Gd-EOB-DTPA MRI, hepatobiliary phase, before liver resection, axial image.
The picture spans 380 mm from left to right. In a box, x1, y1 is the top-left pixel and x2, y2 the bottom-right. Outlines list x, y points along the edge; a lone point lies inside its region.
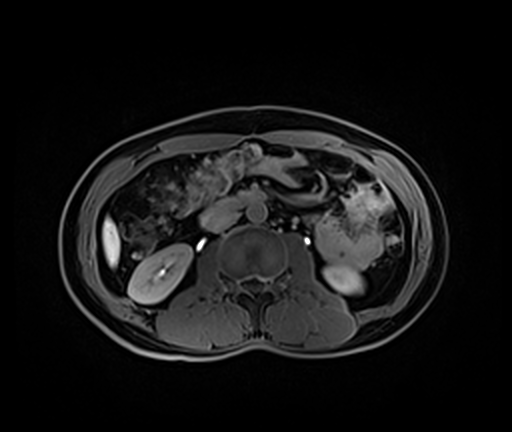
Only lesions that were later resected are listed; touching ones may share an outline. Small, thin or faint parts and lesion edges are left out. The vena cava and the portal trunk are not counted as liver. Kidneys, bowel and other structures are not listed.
The liver is seen at x1=104 y1=220 x2=119 y2=265. The right paraspinal muscle group occupies x1=154 y1=300 x2=249 y2=349. The left paraspinal muscle group occupies x1=262 y1=292 x2=355 y2=345.